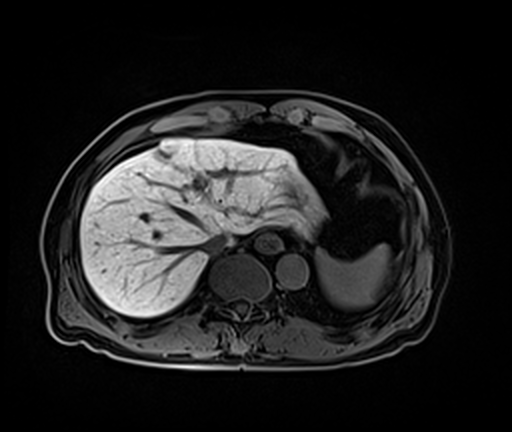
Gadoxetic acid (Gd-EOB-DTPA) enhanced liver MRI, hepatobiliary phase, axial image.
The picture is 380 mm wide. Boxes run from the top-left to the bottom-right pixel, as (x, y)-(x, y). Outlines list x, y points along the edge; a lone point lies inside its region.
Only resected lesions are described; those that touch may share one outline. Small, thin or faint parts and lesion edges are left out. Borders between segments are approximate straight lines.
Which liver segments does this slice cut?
S2, S4, S7 and S8.
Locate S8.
Outline (114, 168) (215, 233) (195, 247) (142, 245) (82, 249) (80, 220) (84, 206) (92, 188).
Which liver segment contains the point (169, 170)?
S4.
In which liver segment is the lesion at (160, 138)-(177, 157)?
S4.
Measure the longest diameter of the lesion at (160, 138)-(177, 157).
About 15 mm.